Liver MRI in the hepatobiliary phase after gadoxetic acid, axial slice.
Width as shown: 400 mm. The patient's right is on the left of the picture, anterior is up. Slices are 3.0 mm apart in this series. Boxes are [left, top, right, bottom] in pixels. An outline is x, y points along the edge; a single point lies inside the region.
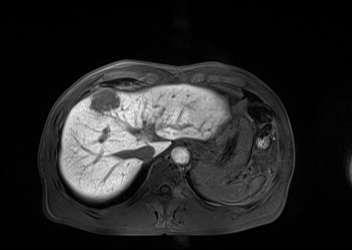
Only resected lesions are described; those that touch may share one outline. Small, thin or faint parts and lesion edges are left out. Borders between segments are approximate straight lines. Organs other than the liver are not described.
Couinaud segment I occupies outline 159,140 167,140 170,142 170,143 164,150 163,150 156,155 154,155 155,153 154,149 147,143 150,141 158,141. Couinaud segment II occupies outline 180,84 208,90 223,101 227,114 226,118 216,127 215,130 208,137 195,138 184,136 168,140 156,133 155,125 153,123 153,112 149,89 157,86. Couinaud segment IV occupies outline 103,89 123,93 136,93 148,90 152,122 148,124 144,123 140,128 132,129 94,93. Couinaud segment VII lies at outline 120,153 134,153 134,156 141,163 130,181 117,193 106,198 93,198 79,193 70,185 61,170 61,154 109,155. Couinaud segment VIII lies at outline 92,94 99,98 131,129 129,131 137,137 139,136 145,142 145,144 136,148 134,152 109,154 61,153 63,129 71,110 80,101 90,97. The lesion is seen at outline 101,90 109,90 119,95 119,105 104,113 99,113 90,109 89,106 92,100 92,94, located in Couinaud segments IV and VIII, 38 mm across on this slice, darker than the surrounding parenchyma.